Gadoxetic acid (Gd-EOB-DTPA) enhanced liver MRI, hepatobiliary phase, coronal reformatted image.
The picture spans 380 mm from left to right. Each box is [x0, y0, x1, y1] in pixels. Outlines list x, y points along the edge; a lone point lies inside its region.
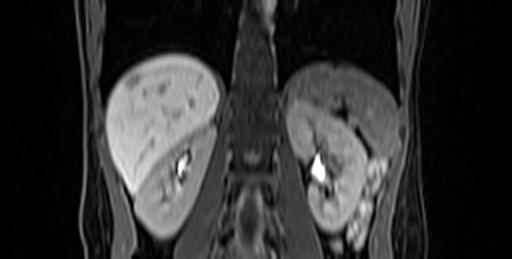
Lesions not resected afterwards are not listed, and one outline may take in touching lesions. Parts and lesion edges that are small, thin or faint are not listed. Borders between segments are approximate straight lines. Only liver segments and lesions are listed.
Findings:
- Segment 6: (139, 135)
- Segment 7: (173, 80)
- Liver lesion: [124, 73, 139, 88]; in segment 7; measuring 14 mm on this slice; hypointense to the surrounding liver